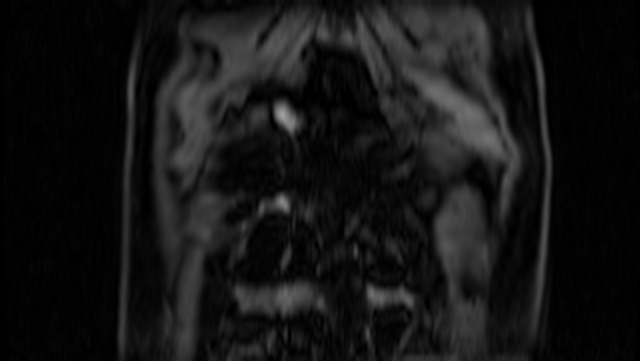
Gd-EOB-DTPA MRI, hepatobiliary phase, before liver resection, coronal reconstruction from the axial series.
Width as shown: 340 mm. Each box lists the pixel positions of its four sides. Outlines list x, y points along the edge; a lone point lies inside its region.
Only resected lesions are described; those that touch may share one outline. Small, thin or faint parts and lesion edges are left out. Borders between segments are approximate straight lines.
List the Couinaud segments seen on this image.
Segment III.